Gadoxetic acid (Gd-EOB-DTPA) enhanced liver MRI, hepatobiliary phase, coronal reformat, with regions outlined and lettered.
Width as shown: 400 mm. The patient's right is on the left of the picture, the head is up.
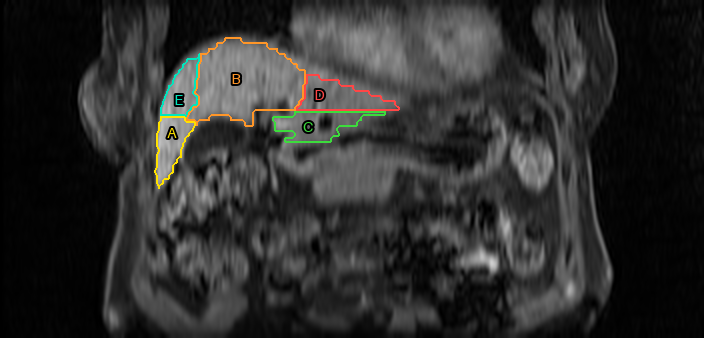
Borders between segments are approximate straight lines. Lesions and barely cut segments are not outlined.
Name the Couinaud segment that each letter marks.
A: Couinaud segment V
B: Couinaud segment IV
C: Couinaud segment III
D: Couinaud segment II
E: Couinaud segment VIII